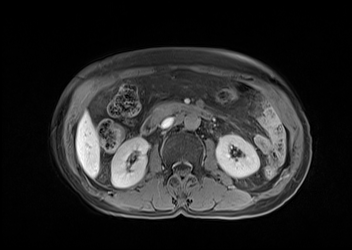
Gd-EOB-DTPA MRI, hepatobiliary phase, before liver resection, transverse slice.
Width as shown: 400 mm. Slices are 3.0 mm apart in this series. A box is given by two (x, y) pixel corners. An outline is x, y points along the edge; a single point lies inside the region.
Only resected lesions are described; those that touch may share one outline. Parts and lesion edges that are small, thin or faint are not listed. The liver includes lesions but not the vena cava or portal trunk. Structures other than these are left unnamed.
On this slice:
- Liver: (77, 113)-(99, 176)
- Right paraspinal muscle group: (114, 179)-(176, 211)
- Left paraspinal muscle group: (185, 178)-(249, 211)
This slice passes through no resected lesion.